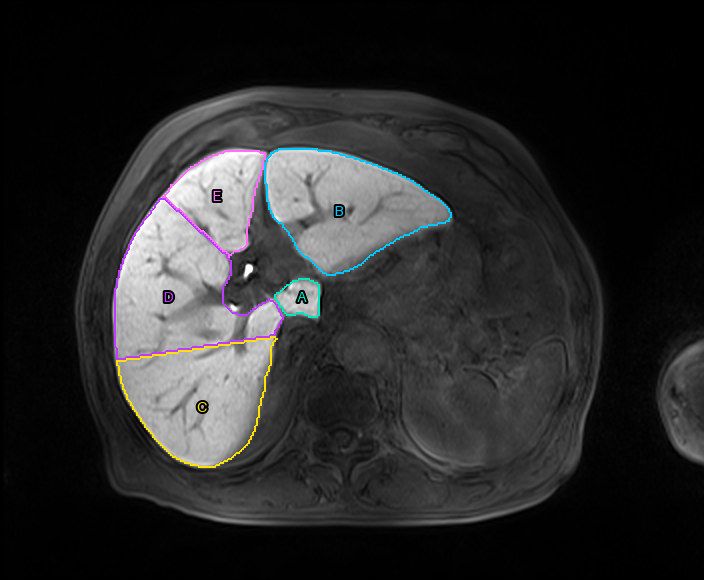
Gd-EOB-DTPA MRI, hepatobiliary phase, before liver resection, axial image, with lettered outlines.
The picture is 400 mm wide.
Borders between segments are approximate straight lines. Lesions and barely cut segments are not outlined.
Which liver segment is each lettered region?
A: S1
B: S3
C: S7
D: S8
E: S4